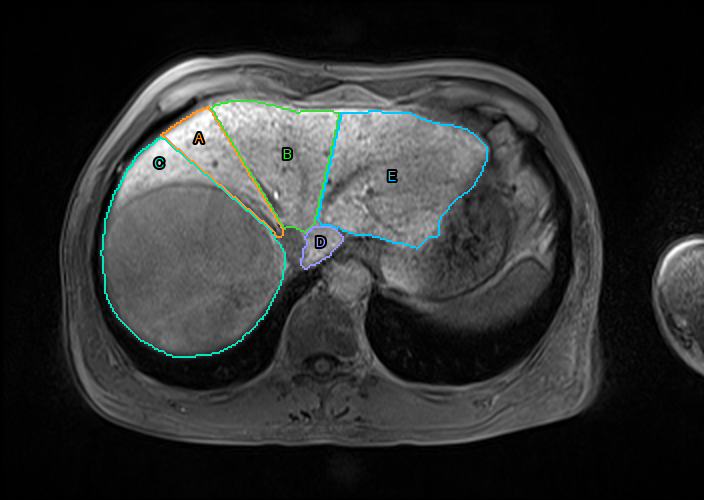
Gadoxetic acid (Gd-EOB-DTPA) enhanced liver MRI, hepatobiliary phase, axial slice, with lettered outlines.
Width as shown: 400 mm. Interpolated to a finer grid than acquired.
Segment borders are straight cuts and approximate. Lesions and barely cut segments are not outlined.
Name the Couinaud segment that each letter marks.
A: segment VIII
B: segment IV
C: segment VII
D: segment I
E: segment II